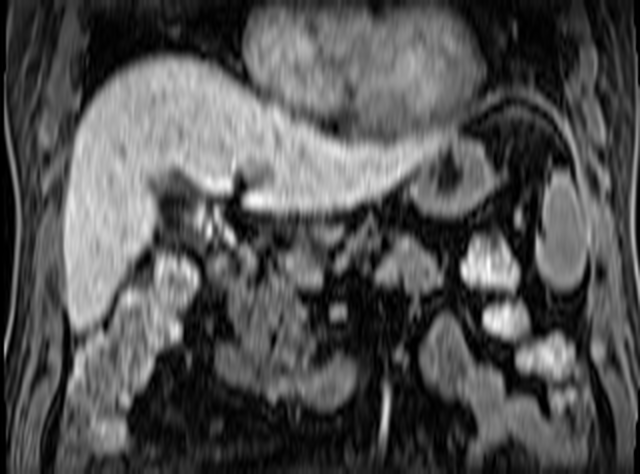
Liver MRI in the hepatobiliary phase after gadoxetic acid, coronal reformat.
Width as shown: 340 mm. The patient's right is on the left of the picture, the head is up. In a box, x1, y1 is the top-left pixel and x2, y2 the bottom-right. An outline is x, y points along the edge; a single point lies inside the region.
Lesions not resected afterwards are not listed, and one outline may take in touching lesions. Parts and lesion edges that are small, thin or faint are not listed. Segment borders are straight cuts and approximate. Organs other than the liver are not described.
Located structures:
- Segment 2: outline 282,119 304,119 311,130 320,132 323,138 346,138 349,145 396,145 399,138 422,138 425,132 452,132 453,136 445,137 432,157 423,157 410,171 265,170 280,143
- Segment 3: outline 275,171 408,171 409,176 401,177 382,196 369,196 358,210 241,210 242,192 258,191 261,184 270,184
- Segment 4: outline 183,59 202,59 269,112 281,113 277,149 270,164 263,166 268,177 235,177 226,196 211,196 180,176 186,169 180,116
- Segment 5: outline 70,178 147,178 147,189 155,205 148,243 137,251 127,274 119,278 119,288 113,291 111,301 90,328 75,328 68,307 64,218
- Segment 8: outline 139,59 181,60 179,116 181,162 185,169 178,177 69,177 72,159 68,153 76,143 82,120 96,93 108,86 117,72 136,66
No lesion that was later resected is cut by this slice.